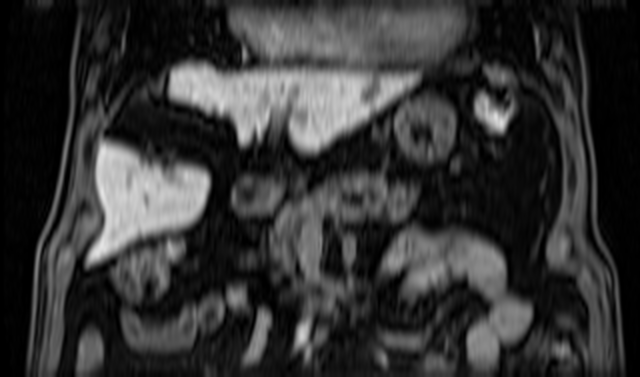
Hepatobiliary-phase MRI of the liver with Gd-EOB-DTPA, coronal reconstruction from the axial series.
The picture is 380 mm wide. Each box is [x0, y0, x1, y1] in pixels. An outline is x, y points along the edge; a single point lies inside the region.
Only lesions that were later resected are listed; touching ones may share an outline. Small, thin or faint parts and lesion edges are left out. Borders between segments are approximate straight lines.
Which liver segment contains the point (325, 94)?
Segment II (left lateral section, superior).
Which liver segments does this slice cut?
Segments II, III, IV, V and VIII.